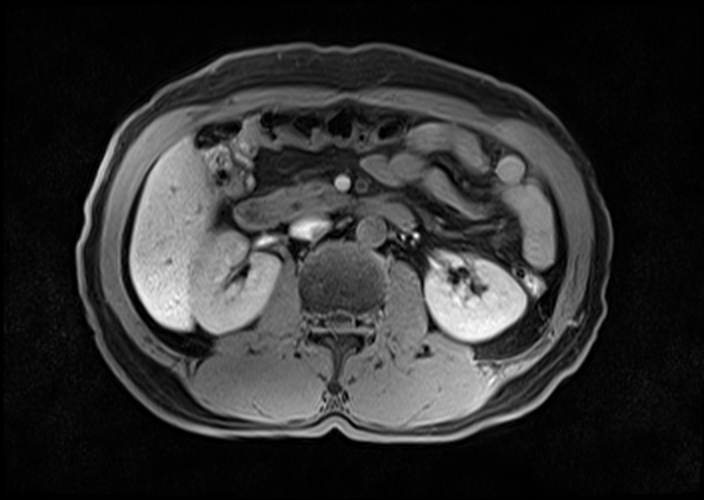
Preoperative liver MRI, hepatobiliary phase (gadoxetate), transverse slice.
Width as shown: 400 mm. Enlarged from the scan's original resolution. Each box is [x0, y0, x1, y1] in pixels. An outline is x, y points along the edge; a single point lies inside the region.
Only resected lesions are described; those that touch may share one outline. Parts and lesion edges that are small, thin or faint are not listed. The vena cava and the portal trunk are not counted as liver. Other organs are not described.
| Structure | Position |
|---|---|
| liver | [130, 134, 211, 329] |
| right paraspinal muscle group (erector spinae) | [194, 344, 331, 417] |
| left paraspinal muscle group (erector spinae) | [340, 344, 491, 423] |
This slice passes through no resected lesion.